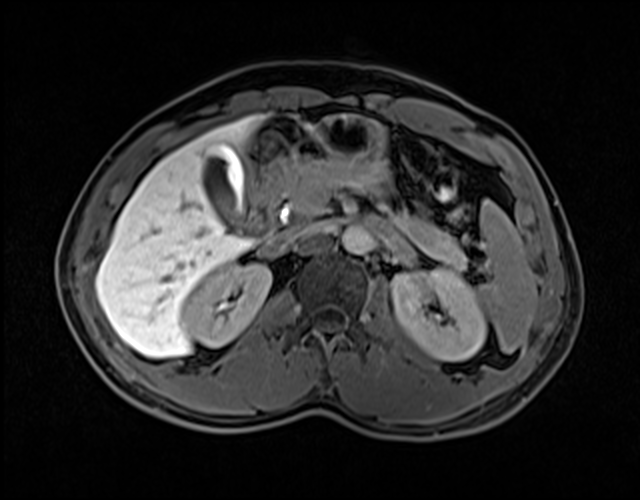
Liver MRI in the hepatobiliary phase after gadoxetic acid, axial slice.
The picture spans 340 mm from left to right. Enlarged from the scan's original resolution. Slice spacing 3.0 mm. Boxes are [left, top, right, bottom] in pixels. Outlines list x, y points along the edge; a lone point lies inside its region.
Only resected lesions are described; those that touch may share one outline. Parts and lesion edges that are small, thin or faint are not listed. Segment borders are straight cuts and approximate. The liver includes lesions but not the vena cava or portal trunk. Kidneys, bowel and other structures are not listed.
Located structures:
- Liver: outline 246,118 253,120 251,131 241,141 210,141 205,146 201,168 201,185 211,209 225,233 239,238 245,247 208,269 181,300 179,327 189,342 189,349 181,355 146,355 116,331 98,295 98,272 112,245 116,224 144,178 166,156 222,126
- Spleen: [480, 202, 533, 351]
- Right paraspinal musculature: [158, 342, 317, 411]
- Left paraspinal musculature: [334, 348, 507, 421]
This slice passes through no resected lesion.